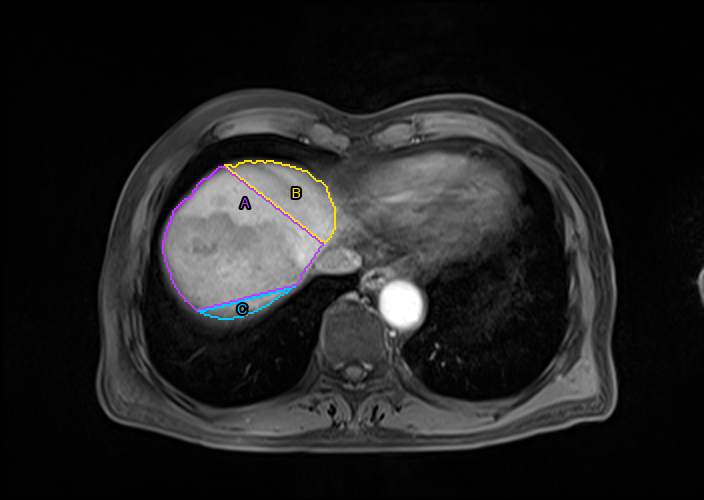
Gd-EOB-DTPA MRI, hepatobiliary phase, before liver resection, axial slice, with lettered outlines.
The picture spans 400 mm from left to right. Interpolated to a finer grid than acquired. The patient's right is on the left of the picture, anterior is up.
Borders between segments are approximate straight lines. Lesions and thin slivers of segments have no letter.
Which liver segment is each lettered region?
A: Couinaud segment VIII
B: Couinaud segment IV
C: Couinaud segment VII